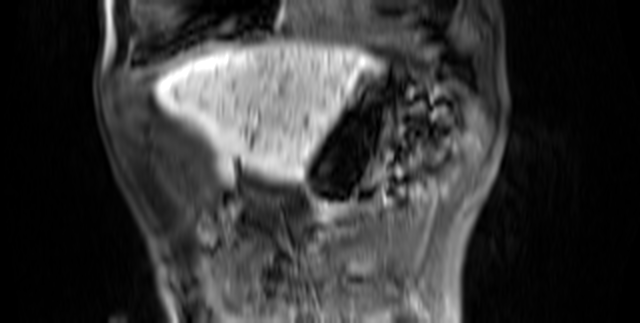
Gd-EOB-DTPA MRI, hepatobiliary phase, before liver resection, coronal reformatted image.
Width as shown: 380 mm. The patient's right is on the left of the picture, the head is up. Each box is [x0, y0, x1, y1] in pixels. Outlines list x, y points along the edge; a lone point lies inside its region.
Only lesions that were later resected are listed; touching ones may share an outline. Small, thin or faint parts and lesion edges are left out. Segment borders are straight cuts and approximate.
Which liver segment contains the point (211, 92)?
S4.
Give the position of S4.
Outline 243,45 257,46 257,64 247,71 247,104 253,107 253,115 239,155 231,162 231,175 225,176 218,165 216,147 196,125 165,110 156,87 182,61 208,56 211,50 241,50.
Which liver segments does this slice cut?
S2, S3 and S4.